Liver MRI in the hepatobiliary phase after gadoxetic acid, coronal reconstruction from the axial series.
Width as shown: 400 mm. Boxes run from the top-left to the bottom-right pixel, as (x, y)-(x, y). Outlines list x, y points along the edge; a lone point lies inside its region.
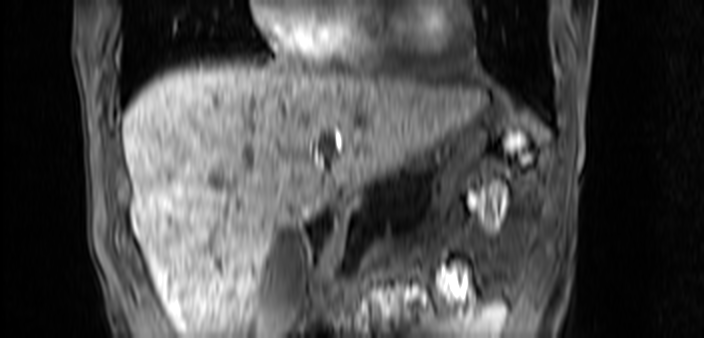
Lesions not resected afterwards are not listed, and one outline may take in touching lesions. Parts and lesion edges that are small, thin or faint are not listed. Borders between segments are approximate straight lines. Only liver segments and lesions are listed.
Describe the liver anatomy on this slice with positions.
Segment II (left lateral section, superior) is seen at outline (288, 79) (473, 85) (477, 95) (487, 96) (487, 104) (477, 120) (453, 120) (451, 125) (463, 130) (443, 131) (433, 147) (326, 147) (326, 133) (336, 125) (328, 112) (336, 107) (326, 104) (320, 89) (291, 89). Segment III (left lateral section, inferior) is seen at outline (326, 148) (433, 148) (433, 151) (403, 157) (400, 163) (391, 165) (392, 173) (373, 173) (362, 189) (347, 189) (344, 184) (335, 184) (328, 173) (332, 154) (327, 153). Segment IV (left medial section) lies at outline (266, 74) (286, 74) (291, 90) (320, 90) (335, 107) (327, 112) (335, 125) (325, 133) (321, 172) (339, 199) (294, 226) (266, 225) (274, 207) (262, 204) (266, 191) (256, 188) (260, 175) (248, 157) (254, 109) (248, 91). Segment V (right anterior section, inferior) lies at outline (171, 200) (261, 201) (273, 207) (265, 223) (273, 227) (273, 241) (253, 302) (251, 337) (182, 337) (172, 326) (146, 267) (146, 259) (156, 254) (142, 252) (154, 246) (145, 238) (164, 236) (162, 223) (170, 220) (164, 201). Segment VI (right posterior section, inferior) occupies outline (133, 200) (163, 201) (163, 215) (169, 217) (161, 223) (165, 228) (163, 236) (143, 239) (145, 243) (152, 243) (152, 247) (142, 247) (134, 236) (130, 220) (130, 202). Segment VII (right posterior section, superior) is seen at outline (153, 79) (198, 84) (189, 93) (213, 101) (201, 112) (213, 120) (191, 128) (203, 157) (187, 159) (189, 178) (173, 186) (181, 194) (135, 200) (124, 167) (124, 122). Segment VIII (right anterior section, superior) is seen at outline (177, 63) (265, 74) (249, 85) (253, 109) (245, 133) (264, 200) (172, 199) (182, 194) (174, 186) (190, 178) (188, 159) (204, 157) (192, 128) (214, 120) (202, 114) (214, 101) (190, 93) (198, 83) (158, 78) (159, 69).
No lesion that was later resected is cut by this slice.